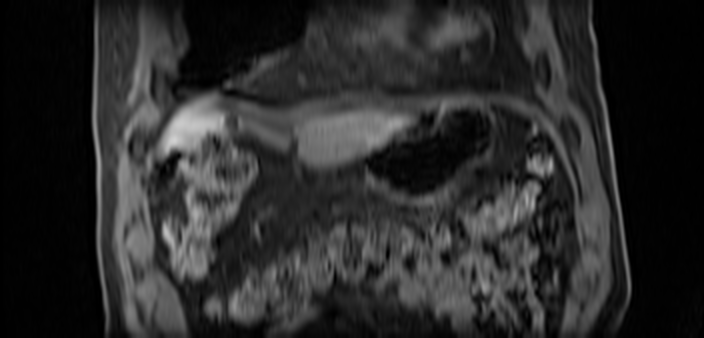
Preoperative liver MRI, hepatobiliary phase (gadoxetate), coronal reformatted image.
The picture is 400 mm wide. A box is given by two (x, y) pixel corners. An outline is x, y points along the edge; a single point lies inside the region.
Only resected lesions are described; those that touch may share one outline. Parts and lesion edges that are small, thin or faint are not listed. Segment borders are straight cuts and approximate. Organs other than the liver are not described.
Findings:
- Segment II: outline (331, 111) (404, 111) (403, 120) (410, 121) (411, 125) (394, 136) (294, 136) (297, 121) (311, 121) (313, 116) (328, 116)
- Segment III: outline (299, 137) (376, 137) (381, 146) (367, 152) (365, 157) (351, 157) (348, 163) (341, 163) (338, 168) (309, 168) (304, 159) (298, 157)
- Segment IV: outline (191, 100) (212, 100) (215, 109) (227, 116) (248, 116) (249, 120) (239, 122) (241, 127) (293, 132) (293, 136) (290, 142) (263, 142) (260, 136) (205, 136) (192, 147) (159, 152) (162, 128)
This slice passes through no resected lesion.